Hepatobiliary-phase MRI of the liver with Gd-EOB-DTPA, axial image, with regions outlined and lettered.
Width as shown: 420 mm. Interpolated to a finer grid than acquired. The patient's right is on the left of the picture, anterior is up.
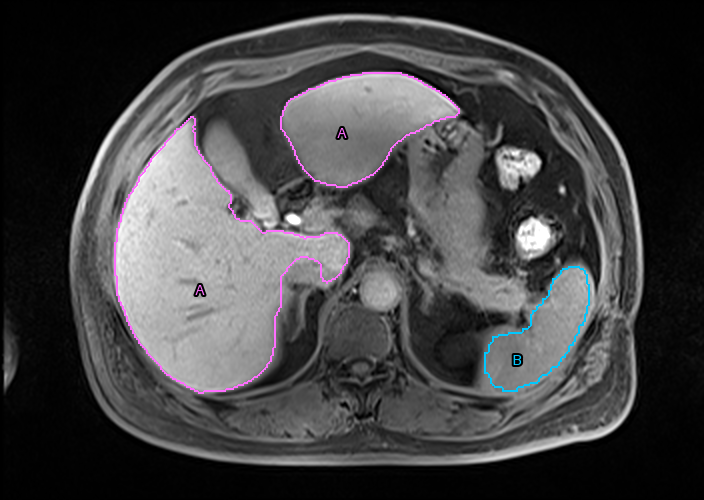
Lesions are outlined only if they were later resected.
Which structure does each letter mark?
A: liver
B: spleen